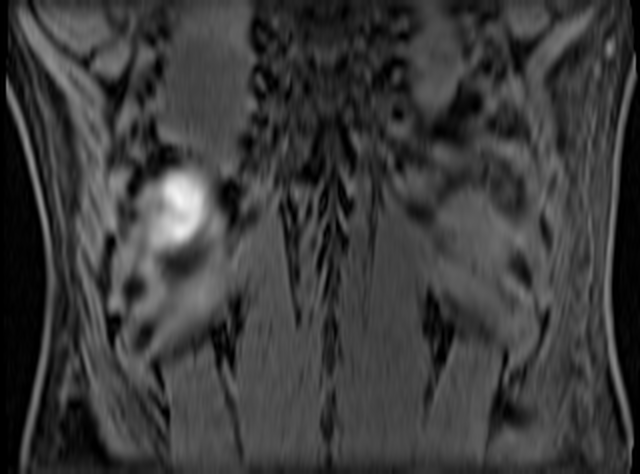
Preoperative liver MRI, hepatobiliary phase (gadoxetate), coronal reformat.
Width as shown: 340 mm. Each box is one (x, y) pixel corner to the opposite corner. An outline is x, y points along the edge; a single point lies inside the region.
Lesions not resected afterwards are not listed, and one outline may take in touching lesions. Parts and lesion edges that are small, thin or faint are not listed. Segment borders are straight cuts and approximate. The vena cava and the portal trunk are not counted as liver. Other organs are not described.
Anatomy and findings:
- Liver: outline 169,178 190,178 193,184 200,184 201,202 208,204 209,209 199,212 200,229 189,229 186,236 177,238 176,243 155,243 155,237 164,235 158,225 166,215 166,192 160,189 160,185 166,184
No lesion that was later resected is cut by this slice.